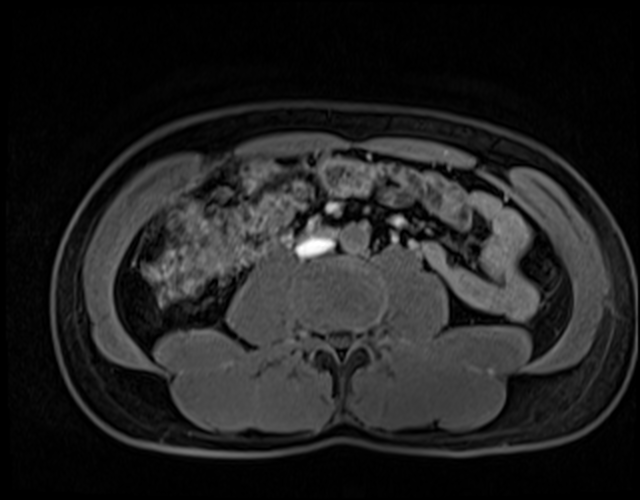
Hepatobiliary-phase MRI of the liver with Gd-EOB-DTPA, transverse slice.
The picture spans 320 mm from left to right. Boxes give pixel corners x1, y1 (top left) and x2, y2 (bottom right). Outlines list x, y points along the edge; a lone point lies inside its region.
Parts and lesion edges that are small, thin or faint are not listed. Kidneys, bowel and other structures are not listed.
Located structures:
- Right paraspinal musculature: x1=172 y1=356 x2=329 y2=431
- Left paraspinal musculature: x1=350 y1=350 x2=503 y2=427